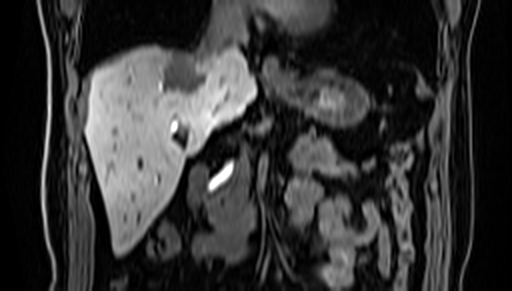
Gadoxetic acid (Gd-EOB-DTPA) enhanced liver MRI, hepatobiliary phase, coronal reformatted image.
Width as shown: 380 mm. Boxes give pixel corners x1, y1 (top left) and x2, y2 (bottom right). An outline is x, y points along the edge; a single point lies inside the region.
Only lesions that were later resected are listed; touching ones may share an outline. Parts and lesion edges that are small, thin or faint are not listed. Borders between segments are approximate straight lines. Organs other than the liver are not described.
Segment I (caudate lobe) is seen at (233, 87). Segment V (right anterior section, inferior): (138, 163). Segment VIII (right anterior section, superior) lies at (148, 76). The liver lesion lies at x1=162 y1=49 x2=205 y2=96, located in segment VIII, longest diameter 40 mm here, hypointense to the surrounding liver.